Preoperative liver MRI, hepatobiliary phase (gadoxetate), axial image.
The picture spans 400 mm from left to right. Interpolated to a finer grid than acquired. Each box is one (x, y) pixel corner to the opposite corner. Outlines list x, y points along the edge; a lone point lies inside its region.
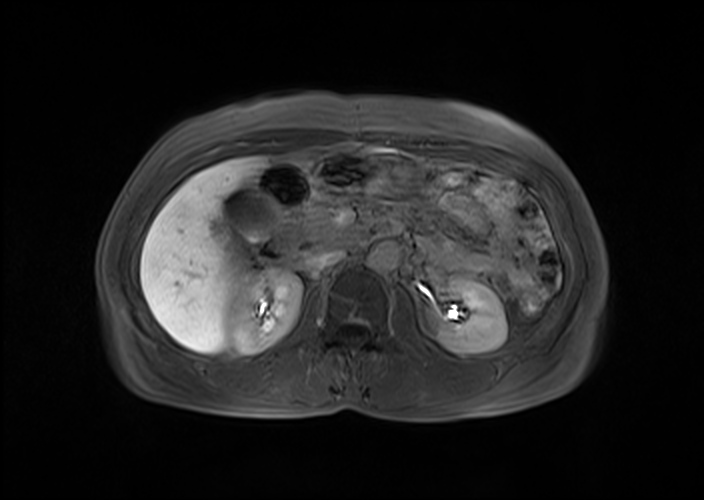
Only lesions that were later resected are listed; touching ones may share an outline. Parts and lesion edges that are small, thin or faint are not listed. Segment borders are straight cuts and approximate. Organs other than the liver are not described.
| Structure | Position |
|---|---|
| S4 | (232, 175) |
| S5 | (179, 241) |
| S6 | (188, 305) |
This slice passes through no resected lesion.